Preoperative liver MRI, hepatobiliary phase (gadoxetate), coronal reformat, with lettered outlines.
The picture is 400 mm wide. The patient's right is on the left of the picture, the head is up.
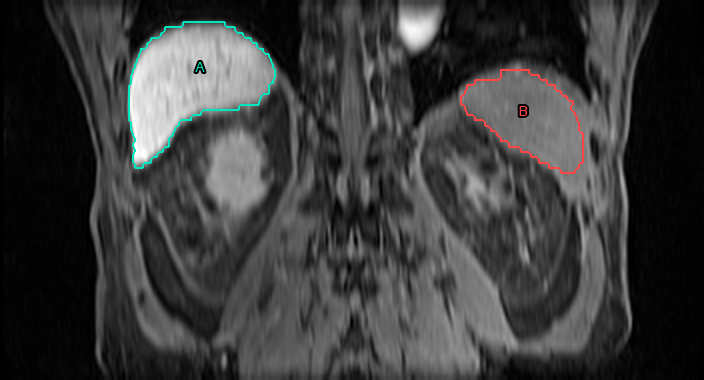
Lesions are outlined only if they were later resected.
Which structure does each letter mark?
A: liver
B: spleen